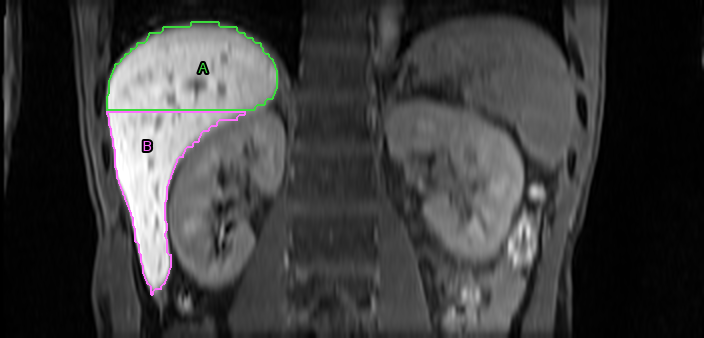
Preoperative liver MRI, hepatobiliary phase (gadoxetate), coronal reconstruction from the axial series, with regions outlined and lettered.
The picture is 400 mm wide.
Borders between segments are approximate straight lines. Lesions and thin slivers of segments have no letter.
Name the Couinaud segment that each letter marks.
A: Couinaud segment VII
B: Couinaud segment VI